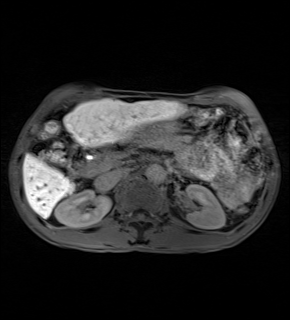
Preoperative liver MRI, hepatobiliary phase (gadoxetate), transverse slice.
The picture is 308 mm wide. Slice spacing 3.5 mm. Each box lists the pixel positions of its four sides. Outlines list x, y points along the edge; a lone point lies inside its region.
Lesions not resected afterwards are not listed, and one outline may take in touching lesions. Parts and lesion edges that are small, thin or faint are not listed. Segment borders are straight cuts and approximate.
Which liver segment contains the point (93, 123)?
Segment 3.
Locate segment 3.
Outline (103, 99) (125, 103) (141, 101) (175, 102) (181, 105) (184, 109) (179, 114) (170, 118) (152, 120) (136, 125) (125, 136) (119, 139) (105, 141) (98, 144) (83, 143) (67, 128) (64, 119) (79, 105).
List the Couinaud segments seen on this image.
Segments 3, 5 and 6.
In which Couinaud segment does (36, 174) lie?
Segment 5.
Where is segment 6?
Outline (69, 184) (72, 187) (71, 190) (64, 194) (55, 203) (49, 215) (46, 217) (43, 217) (31, 206) (25, 191) (25, 190) (57, 187).
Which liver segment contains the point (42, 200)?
Segment 6.